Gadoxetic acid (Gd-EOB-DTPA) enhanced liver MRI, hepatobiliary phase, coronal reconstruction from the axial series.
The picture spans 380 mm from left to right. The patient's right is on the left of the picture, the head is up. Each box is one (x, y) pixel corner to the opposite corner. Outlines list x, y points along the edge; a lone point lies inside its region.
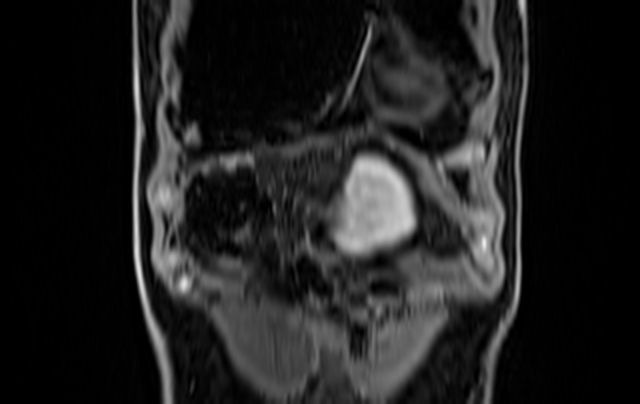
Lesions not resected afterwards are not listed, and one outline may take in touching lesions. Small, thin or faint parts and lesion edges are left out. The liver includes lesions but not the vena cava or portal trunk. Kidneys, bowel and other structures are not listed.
The liver lies at (324, 157) to (417, 251).
No resected lesion lies on this slice.